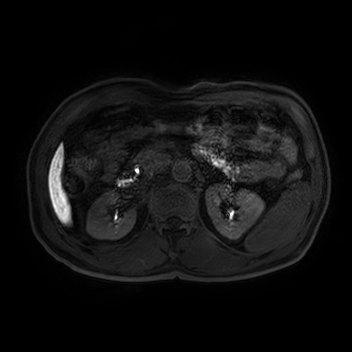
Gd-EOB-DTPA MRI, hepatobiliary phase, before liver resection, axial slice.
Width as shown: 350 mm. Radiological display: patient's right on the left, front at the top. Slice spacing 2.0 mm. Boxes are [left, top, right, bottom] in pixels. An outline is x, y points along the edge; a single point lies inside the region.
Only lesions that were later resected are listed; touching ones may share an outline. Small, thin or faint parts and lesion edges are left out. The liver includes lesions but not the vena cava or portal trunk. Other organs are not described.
Located structures:
- Liver: outline 60,146 62,147 62,157 59,171 59,182 60,188 69,207 70,219 68,222 63,222 56,213 52,202 49,186 49,175 51,164
- Spleen: outline 298,183 303,184 307,189 309,207 297,228 286,239 276,245 259,249 258,251 248,248 247,240 250,234 256,230 263,218 280,202 286,191
- Right paraspinal muscle group (erector spinae): [102, 235, 169, 271]
- Left paraspinal muscle group (erector spinae): [178, 234, 246, 271]
This slice passes through no resected lesion.